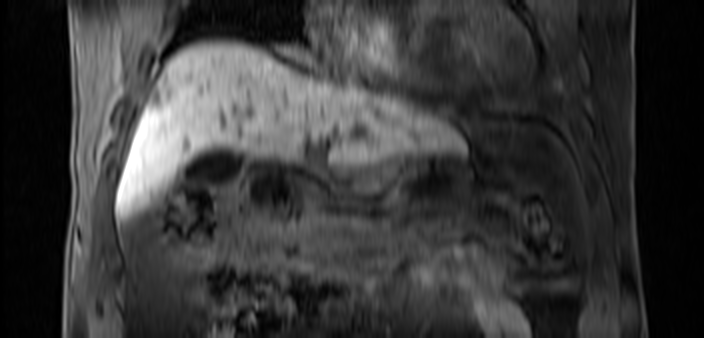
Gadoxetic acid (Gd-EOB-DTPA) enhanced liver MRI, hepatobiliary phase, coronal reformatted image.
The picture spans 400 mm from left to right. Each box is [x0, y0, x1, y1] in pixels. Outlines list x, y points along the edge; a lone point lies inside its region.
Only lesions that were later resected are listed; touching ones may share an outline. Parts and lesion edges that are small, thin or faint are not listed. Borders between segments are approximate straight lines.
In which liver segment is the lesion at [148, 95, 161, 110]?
Segment VIII.
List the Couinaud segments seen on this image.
Segments II, III, IV, V and VIII.
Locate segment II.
Outline 330,90 344,90 347,95 396,95 399,100 408,100 419,111 436,116 438,121 448,121 455,131 321,131 312,122 326,109 322,101 328,98.
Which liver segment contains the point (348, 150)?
Segment III.
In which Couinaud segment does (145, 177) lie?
Segment V.
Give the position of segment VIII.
Outline 154,80 169,90 184,90 193,98 181,99 174,110 159,110 143,122 147,146 157,152 128,152 136,130 134,122 146,109.